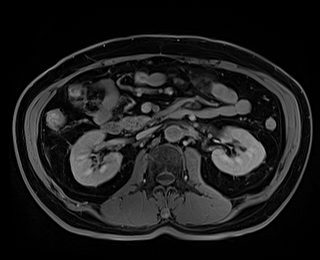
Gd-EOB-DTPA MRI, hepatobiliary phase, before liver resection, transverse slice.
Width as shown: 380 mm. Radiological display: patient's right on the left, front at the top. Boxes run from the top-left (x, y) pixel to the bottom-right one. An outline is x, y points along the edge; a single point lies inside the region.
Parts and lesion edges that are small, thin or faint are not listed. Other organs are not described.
The right back muscle group (paraspinal) occupies outline 143,191 145,192 148,200 158,192 163,197 162,205 156,214 155,221 145,224 122,224 110,220 103,214 102,206 106,202. The left back muscle group (paraspinal) is seen at outline 186,193 193,193 210,199 227,201 230,204 230,211 223,218 210,223 193,224 179,222 169,206 169,197 172,194 177,194 180,197 184,197.